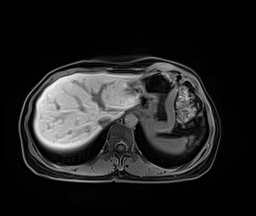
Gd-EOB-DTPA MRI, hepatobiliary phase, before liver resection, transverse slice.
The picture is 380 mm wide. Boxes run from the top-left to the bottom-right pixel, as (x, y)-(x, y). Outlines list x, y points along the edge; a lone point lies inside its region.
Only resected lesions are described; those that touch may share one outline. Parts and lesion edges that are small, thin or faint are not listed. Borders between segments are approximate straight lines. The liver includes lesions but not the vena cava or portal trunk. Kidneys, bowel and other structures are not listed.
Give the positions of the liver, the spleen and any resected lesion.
The liver occupies outline (76, 73) (105, 73) (112, 75) (139, 74) (139, 77) (129, 80) (125, 88) (129, 94) (136, 98) (136, 103) (124, 109) (120, 116) (115, 119) (112, 120) (108, 117) (101, 117) (97, 122) (100, 129) (95, 135) (81, 145) (73, 148) (53, 148) (43, 143) (35, 131) (34, 120) (36, 116) (36, 104) (47, 87) (62, 77). The spleen lies at outline (191, 135) (194, 136) (194, 139) (192, 143) (189, 145) (189, 141) (188, 140) (185, 143) (184, 150) (180, 153) (168, 153) (158, 148) (151, 142) (152, 140) (157, 138) (177, 139) (178, 138) (185, 138) (186, 137) (188, 139).